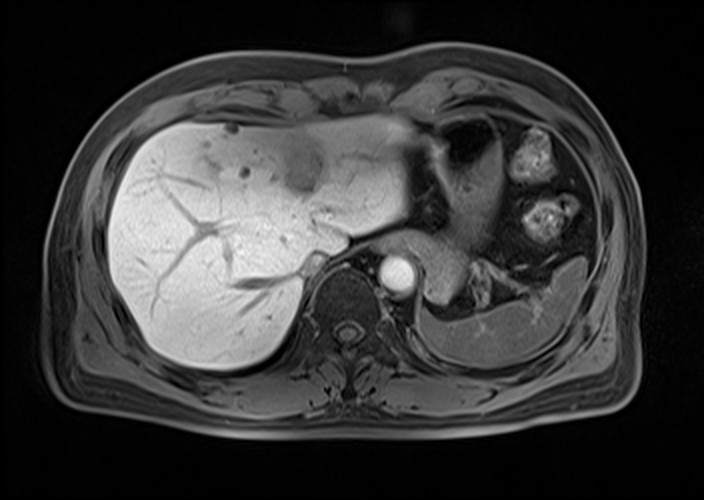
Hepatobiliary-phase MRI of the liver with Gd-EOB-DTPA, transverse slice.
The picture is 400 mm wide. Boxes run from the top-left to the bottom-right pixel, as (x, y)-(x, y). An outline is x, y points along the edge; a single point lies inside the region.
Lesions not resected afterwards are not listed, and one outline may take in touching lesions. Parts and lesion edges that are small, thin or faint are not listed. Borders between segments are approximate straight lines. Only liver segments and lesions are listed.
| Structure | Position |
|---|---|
| segment I | outline (318, 226) (320, 228) (331, 226) (338, 232) (345, 234) (347, 236) (345, 249) (337, 255) (328, 255) (317, 249) (310, 251) (306, 242) (310, 234) (313, 234) (318, 229) |
| segment II | outline (370, 114) (401, 116) (411, 124) (411, 137) (397, 146) (397, 163) (405, 170) (403, 209) (393, 223) (361, 235) (346, 235) (331, 225) (320, 227) (296, 126) (304, 122) (333, 122) |
| segment IV | outline (176, 122) (223, 122) (226, 126) (240, 128) (295, 130) (317, 229) (309, 234) (305, 243) (300, 243) (271, 223) (136, 153) (152, 134) |
| segment VII | (122, 278)-(301, 369) |
| segment VIII | outline (134, 154) (157, 162) (285, 232) (296, 242) (307, 244) (309, 253) (299, 268) (301, 277) (137, 293) (120, 293) (114, 289) (108, 273) (106, 228) (112, 200) |
| hepatic lesion | (282, 138)-(321, 193); located in segments II and IV; 33 mm across on this slice; hypointense to the surrounding liver |